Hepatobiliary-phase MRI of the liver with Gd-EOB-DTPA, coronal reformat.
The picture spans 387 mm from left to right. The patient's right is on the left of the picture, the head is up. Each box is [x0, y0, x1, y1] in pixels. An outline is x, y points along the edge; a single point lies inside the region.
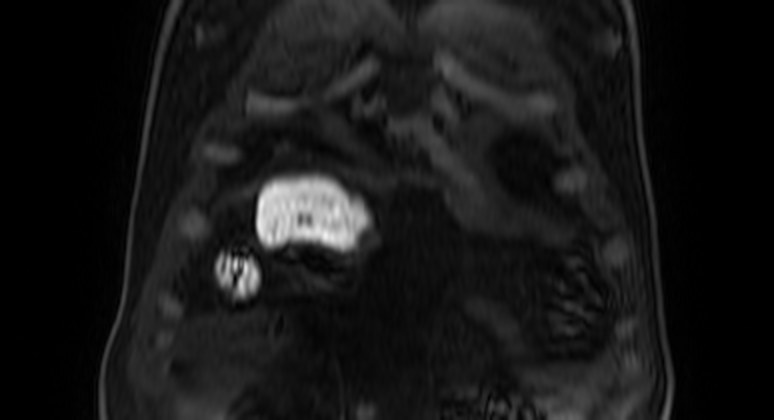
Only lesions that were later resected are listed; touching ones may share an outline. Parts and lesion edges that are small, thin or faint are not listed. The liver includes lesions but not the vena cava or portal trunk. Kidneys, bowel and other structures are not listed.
Liver: outline 259,188 362,192 361,198 367,202 351,203 347,210 361,221 360,232 381,234 363,235 363,240 373,242 361,243 357,239 350,251 331,251 310,239 281,239 272,247 261,247 262,233 252,222 264,202 258,198 262,194.
This slice passes through no resected lesion.